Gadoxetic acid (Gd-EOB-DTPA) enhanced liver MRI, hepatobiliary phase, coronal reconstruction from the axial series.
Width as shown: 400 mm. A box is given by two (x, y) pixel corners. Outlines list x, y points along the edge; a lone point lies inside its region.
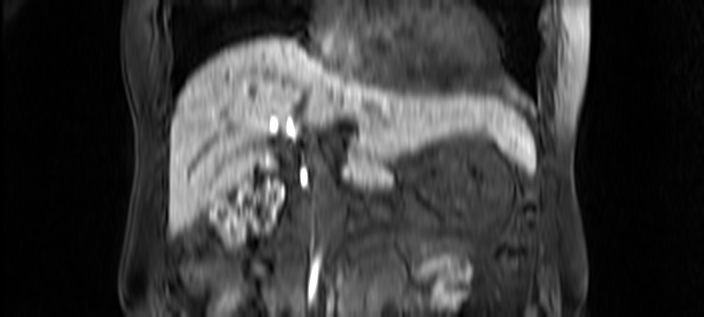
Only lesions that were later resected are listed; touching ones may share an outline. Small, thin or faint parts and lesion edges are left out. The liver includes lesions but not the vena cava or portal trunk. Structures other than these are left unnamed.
{"liver": "outline (257, 37) (290, 37) (335, 79) (510, 106) (533, 138) (535, 172) (486, 131) (451, 131) (377, 163) (393, 175) (390, 189) (357, 189) (342, 175) (360, 151) (360, 117) (345, 115) (267, 136) (259, 146) (279, 159) (279, 172) (251, 173) (218, 200) (197, 200) (169, 237) (170, 128) (182, 91) (219, 53)"}